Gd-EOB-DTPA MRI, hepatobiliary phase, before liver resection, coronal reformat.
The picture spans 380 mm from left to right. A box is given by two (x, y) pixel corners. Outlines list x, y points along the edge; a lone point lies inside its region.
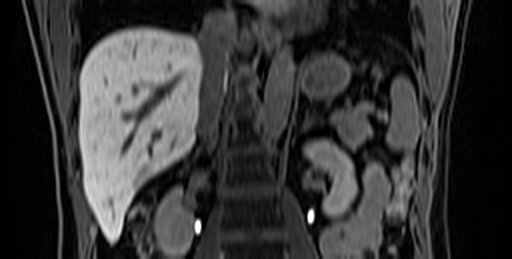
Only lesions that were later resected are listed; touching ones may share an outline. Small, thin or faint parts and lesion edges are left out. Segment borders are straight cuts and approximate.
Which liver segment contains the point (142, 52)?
Segment VII.
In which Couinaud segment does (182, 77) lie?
Segment VIII.
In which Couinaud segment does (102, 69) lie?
Segment VIII.
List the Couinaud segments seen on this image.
Segments VI, VII and VIII.